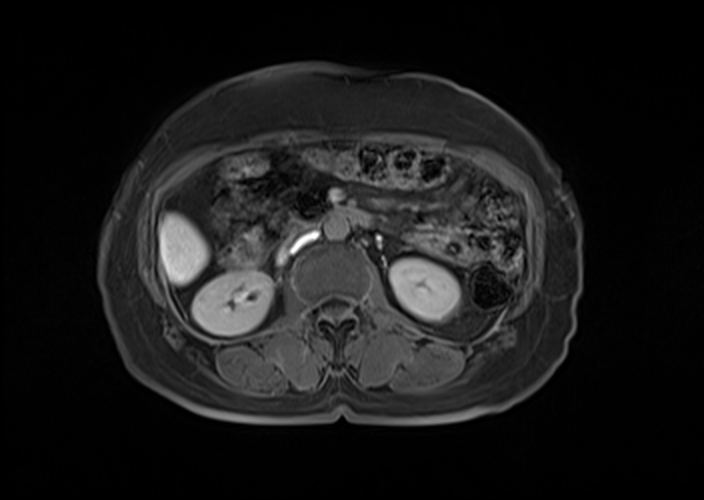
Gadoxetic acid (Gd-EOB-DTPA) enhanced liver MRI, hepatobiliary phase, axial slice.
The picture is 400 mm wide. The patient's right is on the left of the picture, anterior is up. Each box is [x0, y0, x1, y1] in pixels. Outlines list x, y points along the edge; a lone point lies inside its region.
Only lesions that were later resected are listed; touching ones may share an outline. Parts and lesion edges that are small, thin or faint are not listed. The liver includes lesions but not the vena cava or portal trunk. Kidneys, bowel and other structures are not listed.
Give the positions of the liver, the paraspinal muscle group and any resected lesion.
The liver is seen at [160, 212, 211, 285]. The right paraspinal muscle group is seen at [218, 334, 331, 391]. The left paraspinal muscle group occupies [346, 328, 463, 389].